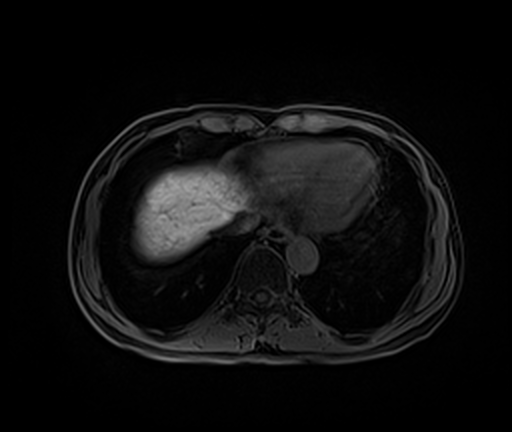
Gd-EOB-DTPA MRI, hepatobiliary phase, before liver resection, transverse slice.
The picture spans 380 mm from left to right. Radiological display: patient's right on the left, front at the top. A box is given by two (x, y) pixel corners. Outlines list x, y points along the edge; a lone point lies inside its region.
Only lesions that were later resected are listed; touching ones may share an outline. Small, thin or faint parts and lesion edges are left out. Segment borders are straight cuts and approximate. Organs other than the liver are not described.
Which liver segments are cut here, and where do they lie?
Couinaud segment II occupies outline (228, 180) (230, 182) (232, 180) (237, 182) (237, 185) (241, 188) (241, 191) (245, 194) (245, 203) (240, 205) (239, 209) (236, 209) (236, 202) (234, 201) (232, 188) (230, 187) (230, 182). Couinaud segment IV occupies outline (194, 168) (209, 168) (223, 174) (229, 182) (237, 211) (224, 219) (158, 183) (162, 176) (170, 172). Couinaud segment VII occupies outline (190, 240) (199, 241) (194, 243) (189, 249) (186, 249) (173, 257) (166, 257) (165, 259) (154, 259) (153, 257) (144, 255) (140, 251) (140, 246) (165, 246) (166, 244) (177, 244) (178, 242) (189, 242). Couinaud segment VIII is seen at outline (154, 184) (179, 194) (225, 221) (210, 229) (201, 239) (165, 245) (140, 245) (136, 239) (136, 218) (148, 190).
No resected lesion lies on this slice.